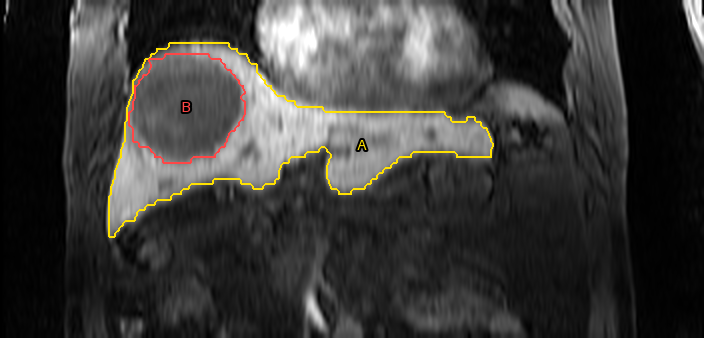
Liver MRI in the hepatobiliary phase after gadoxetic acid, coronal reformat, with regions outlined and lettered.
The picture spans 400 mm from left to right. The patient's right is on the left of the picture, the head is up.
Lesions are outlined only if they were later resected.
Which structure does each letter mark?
A: liver
B: lesion (later resected)